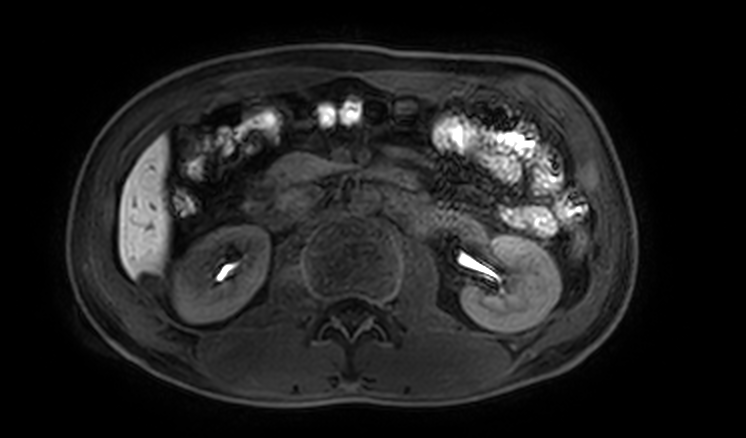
Gd-EOB-DTPA MRI, hepatobiliary phase, before liver resection, axial image.
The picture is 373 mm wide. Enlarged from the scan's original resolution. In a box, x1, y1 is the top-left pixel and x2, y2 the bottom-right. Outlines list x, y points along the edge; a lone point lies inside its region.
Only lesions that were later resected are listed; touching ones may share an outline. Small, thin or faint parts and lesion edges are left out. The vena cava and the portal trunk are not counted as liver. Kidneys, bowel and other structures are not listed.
The liver lies at outline 164,132 167,133 161,197 169,214 169,241 159,266 161,289 152,293 136,283 120,261 118,216 134,164 144,155 148,144. The right back muscle group (paraspinal) is seen at outline 286,320 295,320 308,340 329,340 345,348 345,361 327,389 258,391 226,383 196,363 196,346 206,336 219,336 236,328 263,328. The left back muscle group (paraspinal) occupies outline 406,332 465,334 495,342 509,354 509,367 491,383 461,393 372,391 366,387 368,380 356,363 356,348 376,338 397,344. The hepatic lesion lies at outline 142,270 149,270 157,274 161,281 153,289 144,289 138,283 138,274, longest diameter 12 mm here, darker than the surrounding parenchyma.